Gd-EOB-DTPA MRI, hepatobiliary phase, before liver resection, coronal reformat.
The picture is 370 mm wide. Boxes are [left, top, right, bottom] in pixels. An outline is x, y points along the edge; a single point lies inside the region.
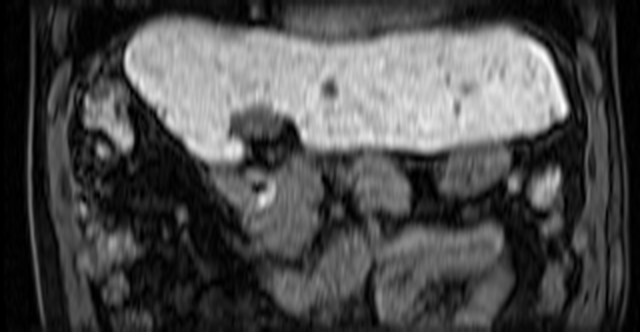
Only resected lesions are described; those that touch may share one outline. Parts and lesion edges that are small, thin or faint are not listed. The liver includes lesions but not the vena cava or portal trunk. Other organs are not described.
The liver lies at [126, 16, 565, 165].